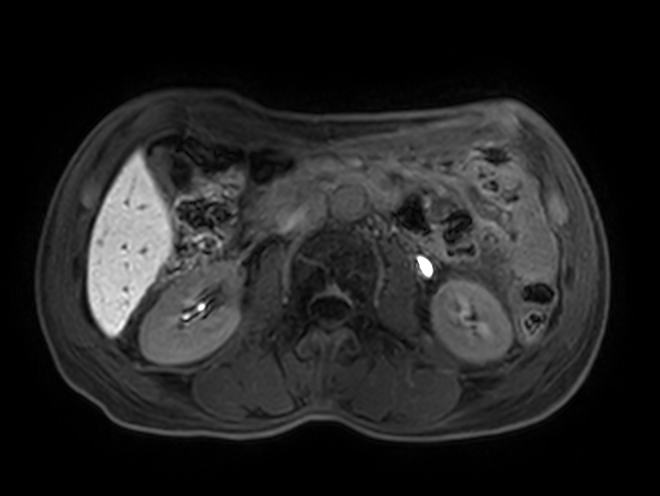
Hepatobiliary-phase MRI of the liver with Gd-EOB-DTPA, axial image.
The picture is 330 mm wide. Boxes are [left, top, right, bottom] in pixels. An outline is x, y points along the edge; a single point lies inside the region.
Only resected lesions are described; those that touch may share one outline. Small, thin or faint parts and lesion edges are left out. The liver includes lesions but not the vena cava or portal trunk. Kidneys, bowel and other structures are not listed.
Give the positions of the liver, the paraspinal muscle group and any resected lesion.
The liver occupies [88, 154, 171, 333]. The right paraspinal muscle group occupies [194, 350, 313, 419]. The left paraspinal muscle group lies at [340, 358, 459, 421].